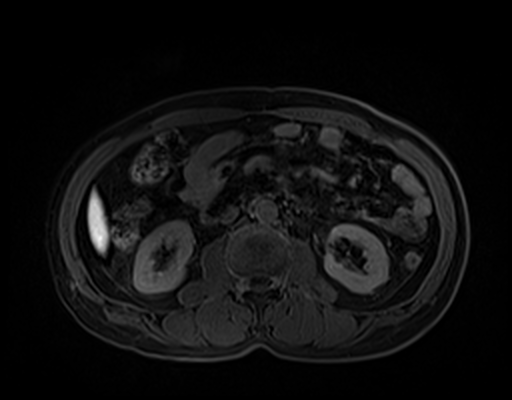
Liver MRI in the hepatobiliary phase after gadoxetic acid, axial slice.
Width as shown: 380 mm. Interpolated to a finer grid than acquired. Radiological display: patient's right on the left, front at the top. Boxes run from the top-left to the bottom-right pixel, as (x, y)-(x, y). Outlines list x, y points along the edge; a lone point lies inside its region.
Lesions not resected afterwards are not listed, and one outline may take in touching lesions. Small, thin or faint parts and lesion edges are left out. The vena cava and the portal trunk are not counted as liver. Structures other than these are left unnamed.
The liver lies at outline (92, 200) (97, 200) (97, 205) (100, 208) (103, 208) (103, 239) (105, 240) (105, 255) (102, 255) (94, 247) (94, 242) (92, 241) (92, 228) (90, 227) (90, 220) (92, 219) (90, 217) (90, 204) (92, 203). The right paraspinal musculature occupies outline (226, 294) (246, 310) (251, 310) (251, 319) (247, 322) (249, 331) (239, 343) (196, 345) (172, 337) (164, 329) (166, 316) (179, 314) (184, 310) (195, 312) (200, 306). The left paraspinal musculature is seen at outline (296, 298) (309, 300) (320, 312) (324, 304) (331, 304) (349, 314) (353, 318) (351, 335) (333, 345) (318, 345) (313, 339) (296, 345) (276, 339) (272, 326) (266, 325) (266, 308) (275, 302) (289, 310).